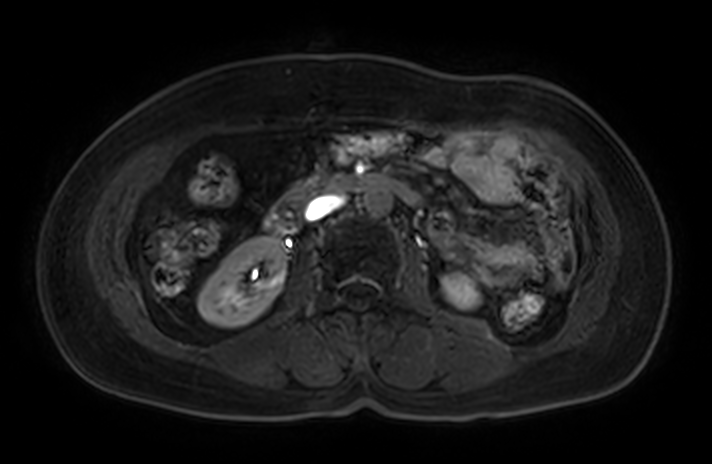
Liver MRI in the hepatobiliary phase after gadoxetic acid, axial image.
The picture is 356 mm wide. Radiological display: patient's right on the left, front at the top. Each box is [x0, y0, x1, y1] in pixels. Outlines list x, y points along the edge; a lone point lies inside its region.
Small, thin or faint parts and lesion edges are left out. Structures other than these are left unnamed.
The right back muscle group (paraspinal) lies at [214, 326, 353, 387]. Left back muscle group (paraspinal): [376, 326, 515, 391].